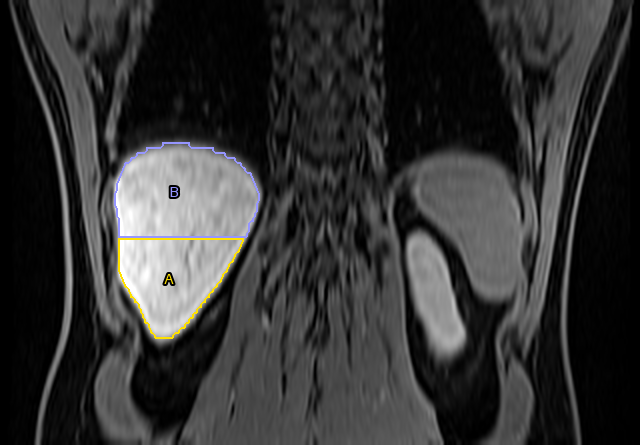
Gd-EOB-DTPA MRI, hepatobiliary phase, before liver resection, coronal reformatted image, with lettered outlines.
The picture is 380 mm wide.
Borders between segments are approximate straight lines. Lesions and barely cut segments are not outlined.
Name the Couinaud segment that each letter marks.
A: S6
B: S7